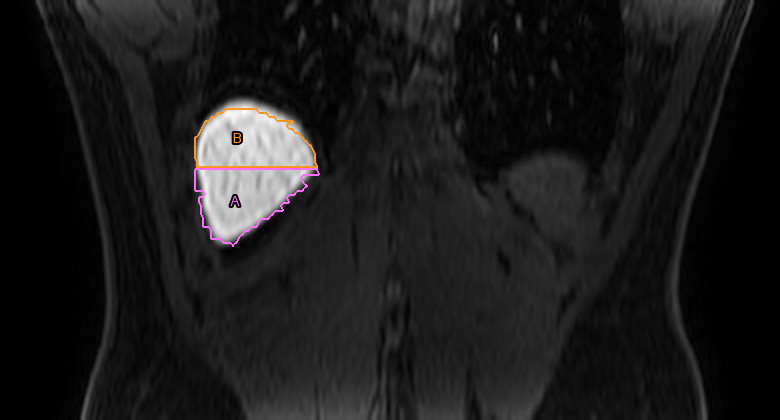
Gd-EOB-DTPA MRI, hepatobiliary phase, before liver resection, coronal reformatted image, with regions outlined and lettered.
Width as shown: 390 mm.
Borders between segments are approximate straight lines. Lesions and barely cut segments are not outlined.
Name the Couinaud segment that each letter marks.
A: segment 6
B: segment 7